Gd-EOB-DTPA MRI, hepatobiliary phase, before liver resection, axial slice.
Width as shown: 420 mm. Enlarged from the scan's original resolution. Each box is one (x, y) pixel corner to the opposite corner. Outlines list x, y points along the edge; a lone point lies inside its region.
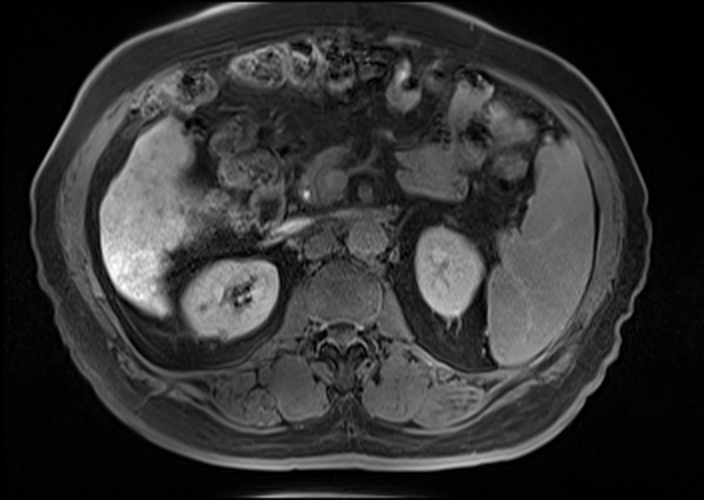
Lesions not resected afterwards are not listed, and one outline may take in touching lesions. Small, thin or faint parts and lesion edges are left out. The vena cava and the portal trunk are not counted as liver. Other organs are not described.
{"liver": "(100, 118) to (189, 315)", "spleen": "(490, 140) to (593, 361)", "right paraspinal muscle group": "(212, 356) to (333, 425)", "left paraspinal muscle group": "(356, 356) to (485, 425)"}
No resected lesion lies on this slice.